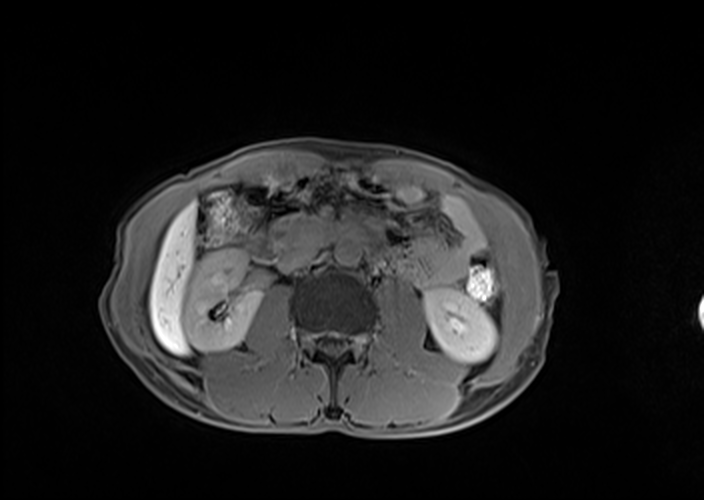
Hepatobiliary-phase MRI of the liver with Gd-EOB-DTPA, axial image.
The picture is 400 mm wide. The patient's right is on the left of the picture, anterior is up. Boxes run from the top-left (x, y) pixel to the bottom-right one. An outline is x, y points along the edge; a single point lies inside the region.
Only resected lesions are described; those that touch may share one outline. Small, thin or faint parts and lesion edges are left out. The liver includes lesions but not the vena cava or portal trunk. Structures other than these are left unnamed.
Liver: (152, 206) to (195, 353). Right paraspinal muscle group: (293, 397). The left paraspinal muscle group is seen at (342, 348) to (455, 425).
No resected lesion lies on this slice.